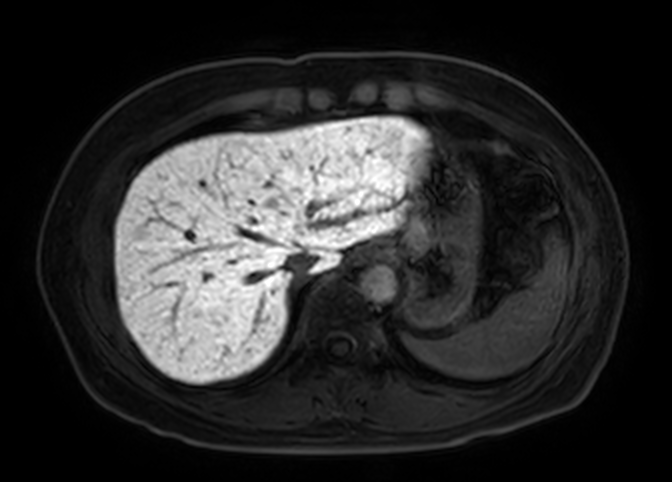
Preoperative liver MRI, hepatobiliary phase (gadoxetate), transverse slice.
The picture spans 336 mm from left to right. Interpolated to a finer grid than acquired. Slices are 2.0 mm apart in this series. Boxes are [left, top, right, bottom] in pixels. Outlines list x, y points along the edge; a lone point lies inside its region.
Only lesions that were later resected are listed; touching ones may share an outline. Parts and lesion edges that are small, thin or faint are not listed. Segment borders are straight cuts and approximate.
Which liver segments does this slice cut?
S1, S2, S4, S7 and S8.
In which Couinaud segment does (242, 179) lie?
S4.
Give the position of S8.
Outline 132,184 193,206 239,228 248,238 259,236 287,248 289,253 279,267 122,311 114,265 116,222.
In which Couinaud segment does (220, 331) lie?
S7.
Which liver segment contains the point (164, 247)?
S8.
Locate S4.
Outline 276,132 281,138 299,232 299,243 293,249 134,183 146,166 182,144 222,134.